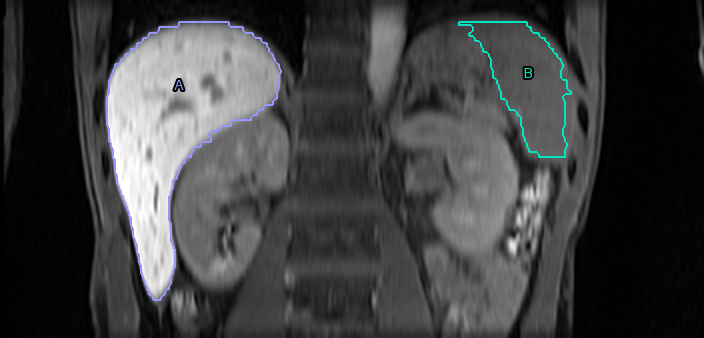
Gadoxetic acid (Gd-EOB-DTPA) enhanced liver MRI, hepatobiliary phase, coronal reconstruction from the axial series, with regions outlined and lettered.
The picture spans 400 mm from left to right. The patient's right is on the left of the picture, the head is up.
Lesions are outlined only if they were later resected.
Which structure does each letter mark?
A: liver
B: spleen